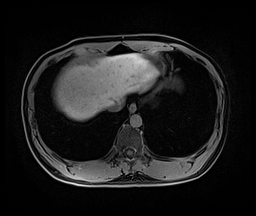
Preoperative liver MRI, hepatobiliary phase (gadoxetate), axial slice.
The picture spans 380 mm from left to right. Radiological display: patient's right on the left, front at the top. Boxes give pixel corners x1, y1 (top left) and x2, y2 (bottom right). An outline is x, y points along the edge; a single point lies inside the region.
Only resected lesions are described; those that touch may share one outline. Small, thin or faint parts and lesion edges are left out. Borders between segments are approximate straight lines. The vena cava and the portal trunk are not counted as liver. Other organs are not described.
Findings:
- Liver: outline 131,53 139,54 145,60 148,61 158,72 153,82 145,90 136,90 128,92 119,99 114,100 108,106 101,108 93,115 84,119 76,119 69,116 58,105 55,94 56,84 62,72 69,66 89,64 100,58
This slice passes through no resected lesion.